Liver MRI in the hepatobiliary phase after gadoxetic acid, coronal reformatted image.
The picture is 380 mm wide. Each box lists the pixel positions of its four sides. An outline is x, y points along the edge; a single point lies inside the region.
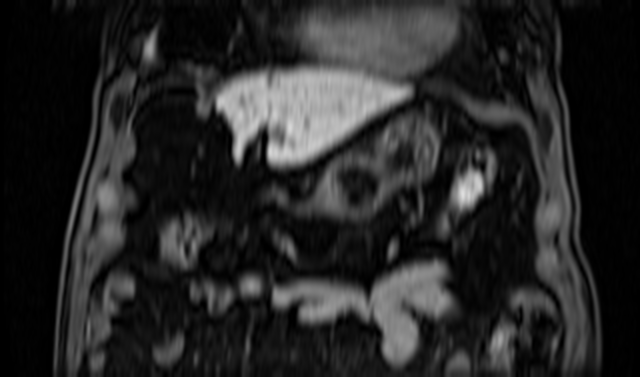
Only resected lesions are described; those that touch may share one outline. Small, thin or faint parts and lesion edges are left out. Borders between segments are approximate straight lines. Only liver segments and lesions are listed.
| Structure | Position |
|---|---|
| segment II | (332, 94) |
| segment III | (290, 147) |
| segment IV | (261, 97) |
No lesion that was later resected is cut by this slice.